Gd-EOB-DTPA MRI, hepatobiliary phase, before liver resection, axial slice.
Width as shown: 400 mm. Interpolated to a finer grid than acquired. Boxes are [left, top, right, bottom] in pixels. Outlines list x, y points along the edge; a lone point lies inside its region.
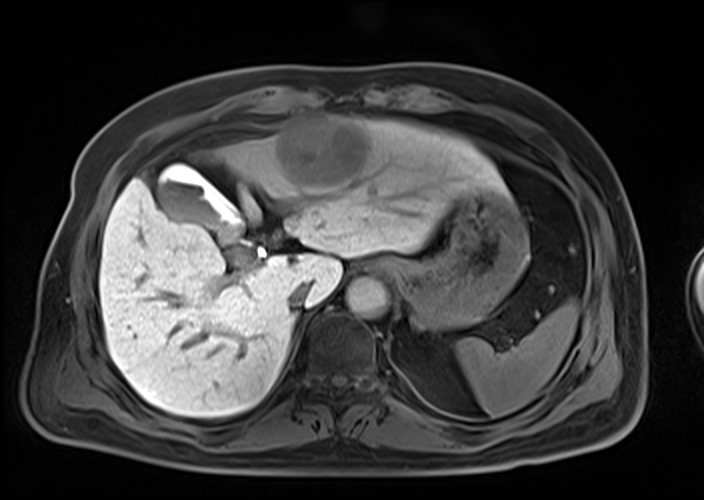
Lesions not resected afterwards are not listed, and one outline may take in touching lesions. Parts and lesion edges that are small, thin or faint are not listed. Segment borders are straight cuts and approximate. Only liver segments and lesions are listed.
Segment I (caudate lobe) is seen at outline 308,252 337,260 343,270 335,289 313,307 304,307 304,302 316,280 310,279 309,283 302,283 290,293 270,261 274,254. Segment III (left lateral section, inferior): [252, 116, 515, 259]. Segment IV (left medial section) lies at outline 248,140 253,144 259,180 259,189 249,188 249,195 261,212 255,225 250,225 242,211 238,180 221,163 204,163 196,159 202,150 225,148. Segment V (right anterior section, inferior): outline 132,180 139,180 149,190 151,199 168,218 178,224 201,226 217,246 228,276 241,278 269,260 291,294 289,307 102,317 98,270 104,234 116,200. Segment VI (right posterior section, inferior) lies at [102, 308, 293, 419]. Liver lesion: [274, 120, 367, 187], lying in segment III, measuring 54 mm on this slice, hypointense to the surrounding liver.